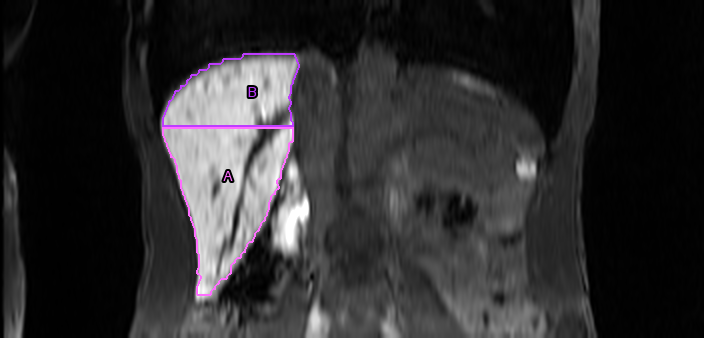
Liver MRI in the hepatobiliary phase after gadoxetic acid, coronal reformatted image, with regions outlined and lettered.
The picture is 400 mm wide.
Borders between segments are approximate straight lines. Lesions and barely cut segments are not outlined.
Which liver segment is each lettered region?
A: segment VI (right posterior section, inferior)
B: segment VII (right posterior section, superior)